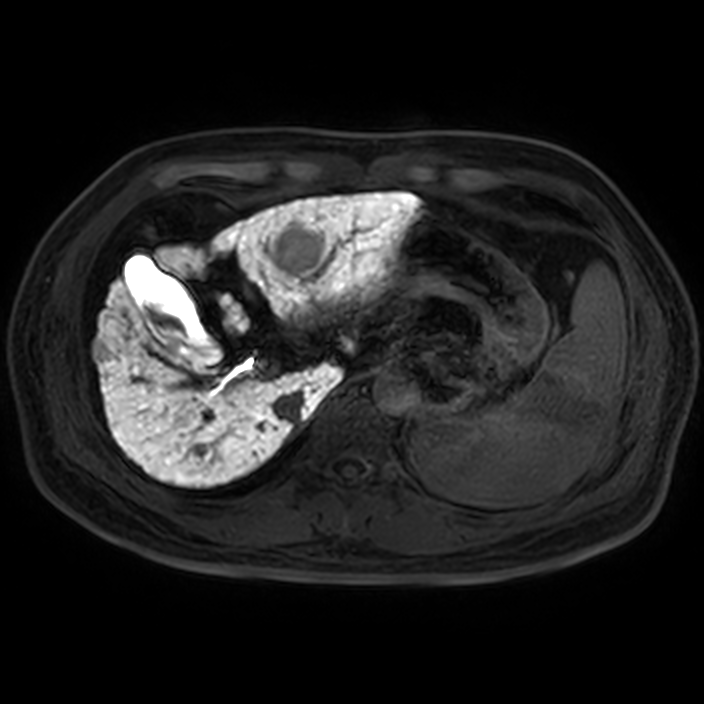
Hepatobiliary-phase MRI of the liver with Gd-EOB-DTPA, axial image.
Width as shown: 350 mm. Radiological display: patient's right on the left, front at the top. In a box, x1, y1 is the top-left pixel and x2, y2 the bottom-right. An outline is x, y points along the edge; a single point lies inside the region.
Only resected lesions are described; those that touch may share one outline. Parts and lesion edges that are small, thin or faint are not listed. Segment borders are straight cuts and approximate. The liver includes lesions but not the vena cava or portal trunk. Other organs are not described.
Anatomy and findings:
- Liver: outline 116,278 145,330 147,353 183,374 194,390 219,396 250,386 275,388 282,376 322,362 335,364 341,379 301,421 302,396 278,393 267,405 293,427 283,443 243,477 219,487 164,483 122,447 106,413 94,350 100,314 108,307 108,292 and box x1=152 y1=246 x2=209 y2=277 and box x1=212 y1=192 x2=417 y2=311 and box x1=218 y1=292 x2=249 y2=333
- Spleen: outline 592,266 607,268 619,286 623,371 611,427 583,471 561,489 531,501 482,501 450,495 432,485 414,457 414,432 465,426 507,408 544,371 550,350 572,331 574,296 586,268
- Focal liver lesion: x1=276 y1=228 x2=323 y2=275; located in segment III; 26 mm across on this slice; darker than the surrounding parenchyma